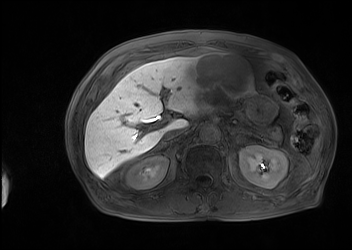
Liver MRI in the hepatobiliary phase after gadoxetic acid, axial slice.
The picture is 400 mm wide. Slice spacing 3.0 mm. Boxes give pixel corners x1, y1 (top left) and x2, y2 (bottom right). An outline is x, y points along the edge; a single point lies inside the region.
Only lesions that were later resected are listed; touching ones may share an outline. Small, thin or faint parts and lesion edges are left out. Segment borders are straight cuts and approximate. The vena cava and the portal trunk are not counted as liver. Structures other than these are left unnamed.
The liver is seen at outline 220,51 247,59 252,66 254,92 236,99 226,109 187,116 167,108 172,90 164,87 159,95 163,110 135,123 136,132 161,130 176,119 185,119 187,126 164,131 151,147 125,159 102,177 93,171 85,156 88,121 127,75 170,56 200,56. The right paraspinal musculature lies at (169, 202). The left paraspinal musculature lies at (234, 202). Liver lesion: x1=187 y1=54 x2=250 y2=109, in segment III, longest diameter 76 mm here, hypointense to the surrounding liver.